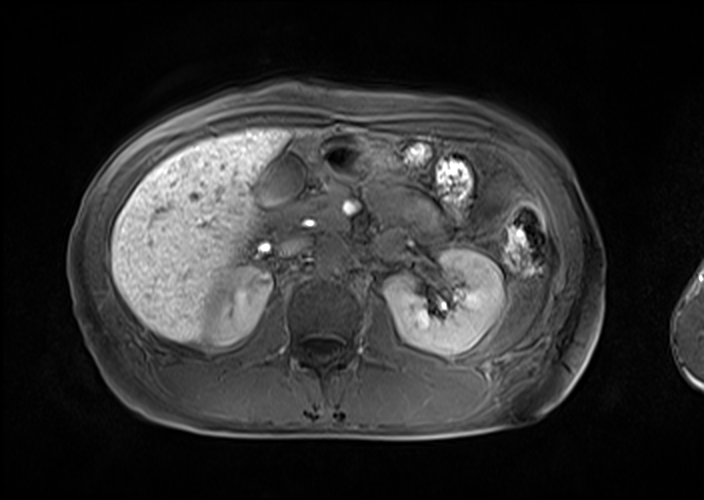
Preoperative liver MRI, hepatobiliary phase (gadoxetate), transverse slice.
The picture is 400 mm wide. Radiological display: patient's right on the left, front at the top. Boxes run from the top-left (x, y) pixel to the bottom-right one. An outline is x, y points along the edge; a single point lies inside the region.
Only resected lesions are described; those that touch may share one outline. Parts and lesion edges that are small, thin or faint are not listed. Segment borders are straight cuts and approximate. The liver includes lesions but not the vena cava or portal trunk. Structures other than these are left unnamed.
The liver occupies outline 264,128 311,128 317,133 290,139 255,182 255,201 261,223 255,231 249,230 249,239 243,244 241,253 207,296 199,312 199,335 193,341 174,341 152,331 124,303 112,275 110,236 122,206 134,190 140,189 140,182 152,168 190,142 234,130. Right paraspinal musculature: (170, 360) to (323, 425). The left paraspinal musculature lies at (330, 368) to (485, 425).
No lesion that was later resected is cut by this slice.